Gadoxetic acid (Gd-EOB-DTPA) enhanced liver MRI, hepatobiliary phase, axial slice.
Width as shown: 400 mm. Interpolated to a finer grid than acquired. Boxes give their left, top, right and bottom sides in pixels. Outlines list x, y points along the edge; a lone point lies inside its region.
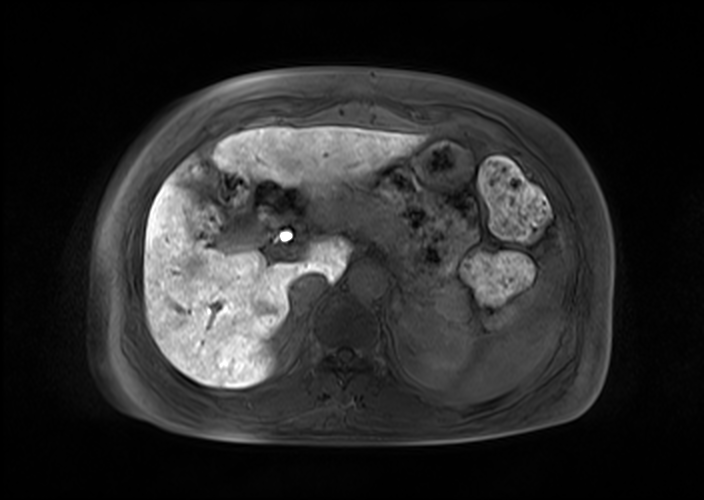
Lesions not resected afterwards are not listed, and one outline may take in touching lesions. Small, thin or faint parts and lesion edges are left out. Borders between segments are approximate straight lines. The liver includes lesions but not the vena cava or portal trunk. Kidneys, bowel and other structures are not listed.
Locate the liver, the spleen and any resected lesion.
The liver occupies outline (192, 152) (205, 175) (185, 186) (191, 194) (185, 215) (193, 235) (214, 252) (259, 252) (271, 266) (303, 262) (312, 242) (330, 236) (351, 244) (351, 257) (337, 281) (330, 283) (323, 273) (302, 273) (289, 284) (289, 313) (269, 340) (273, 371) (247, 389) (206, 387) (186, 377) (162, 355) (146, 327) (148, 212) (162, 184) and outline (266, 126) (375, 128) (402, 134) (431, 134) (431, 141) (423, 149) (386, 163) (371, 173) (317, 187) (286, 187) (242, 179) (214, 165) (212, 148) (218, 140) (230, 132). The spleen lies at outline (538, 312) (547, 312) (551, 316) (551, 331) (547, 332) (543, 357) (537, 360) (535, 367) (521, 381) (512, 383) (509, 389) (481, 399) (466, 397) (462, 385) (464, 378) (480, 363) (482, 352) (502, 336) (527, 326). The hepatic lesion is seen at outline (264, 296) (267, 296) (267, 299) (272, 304) (275, 304) (275, 309) (277, 310) (275, 315) (258, 315) (256, 313) (256, 310) (258, 309) (256, 306), in segment 6, longest diameter 13 mm here, darker than the surrounding parenchyma.